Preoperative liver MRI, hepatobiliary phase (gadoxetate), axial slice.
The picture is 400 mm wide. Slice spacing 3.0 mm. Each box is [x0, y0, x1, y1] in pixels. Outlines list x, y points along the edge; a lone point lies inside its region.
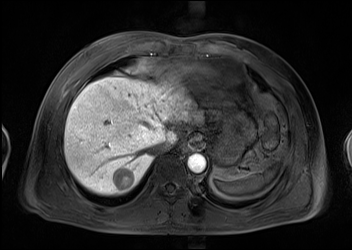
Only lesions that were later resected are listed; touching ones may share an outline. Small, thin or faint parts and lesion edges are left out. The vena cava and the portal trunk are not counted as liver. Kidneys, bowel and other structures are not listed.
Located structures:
- Liver: [64, 77, 191, 194]
- Spleen: [218, 173, 271, 192]
- Hepatic lesion: [112, 168, 134, 190]; longest diameter 27 mm here; darker than the surrounding parenchyma